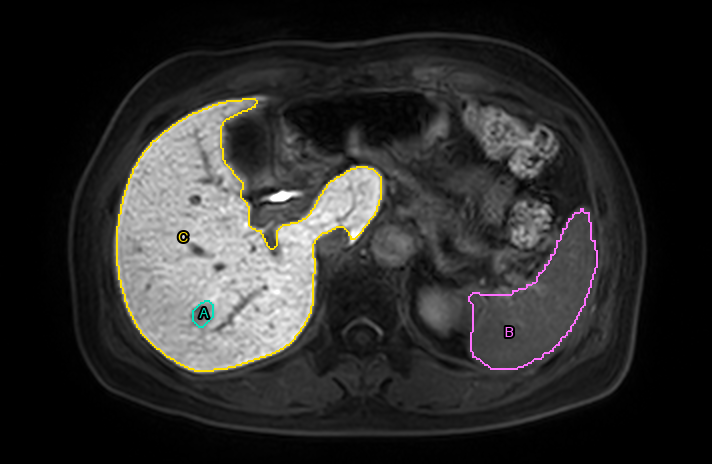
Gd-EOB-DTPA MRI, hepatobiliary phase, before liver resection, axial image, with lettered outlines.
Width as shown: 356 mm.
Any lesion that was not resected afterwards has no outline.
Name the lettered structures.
A: hepatic lesion (later resected)
B: spleen
C: liver